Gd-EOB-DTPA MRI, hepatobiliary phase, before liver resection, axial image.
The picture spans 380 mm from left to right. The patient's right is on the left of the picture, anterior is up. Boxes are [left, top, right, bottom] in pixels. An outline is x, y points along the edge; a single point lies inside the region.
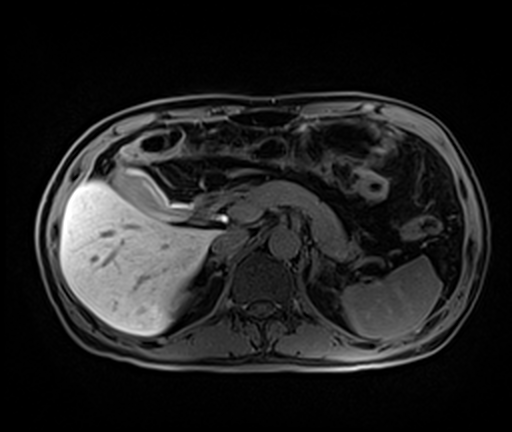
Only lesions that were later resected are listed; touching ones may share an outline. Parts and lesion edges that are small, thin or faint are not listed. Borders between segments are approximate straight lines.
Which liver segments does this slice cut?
Segments V and VI.
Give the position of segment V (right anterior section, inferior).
Outline 86,182 107,184 118,196 140,212 170,226 213,232 205,253 66,281 60,259 64,212 76,188.
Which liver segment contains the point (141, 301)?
Segment VI (right posterior section, inferior).
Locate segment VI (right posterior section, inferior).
Outline 196,256 203,257 197,269 183,284 177,305 171,314 171,321 161,331 151,335 128,333 106,323 82,303 68,285 70,280.
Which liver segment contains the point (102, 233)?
Segment V (right anterior section, inferior).